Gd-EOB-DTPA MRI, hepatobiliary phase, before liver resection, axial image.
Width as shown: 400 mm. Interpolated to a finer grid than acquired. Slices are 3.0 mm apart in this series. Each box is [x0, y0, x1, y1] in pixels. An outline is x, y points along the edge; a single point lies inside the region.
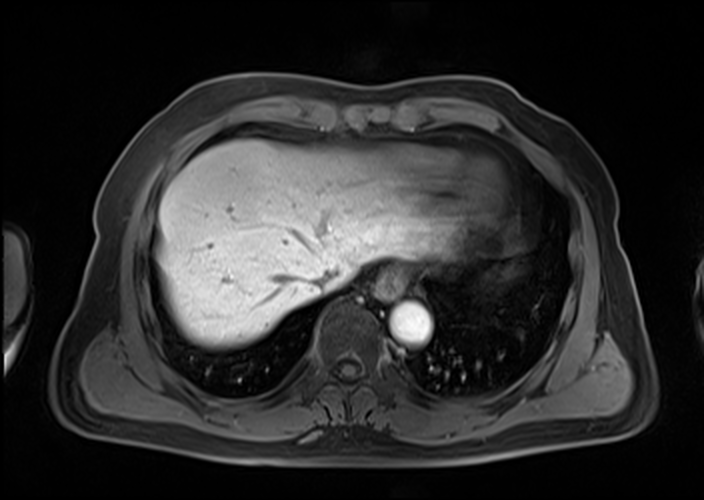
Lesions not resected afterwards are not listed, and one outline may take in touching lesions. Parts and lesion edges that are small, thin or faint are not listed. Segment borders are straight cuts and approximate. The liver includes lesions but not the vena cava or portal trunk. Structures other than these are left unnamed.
Located structures:
- Liver: [158, 140, 427, 345]